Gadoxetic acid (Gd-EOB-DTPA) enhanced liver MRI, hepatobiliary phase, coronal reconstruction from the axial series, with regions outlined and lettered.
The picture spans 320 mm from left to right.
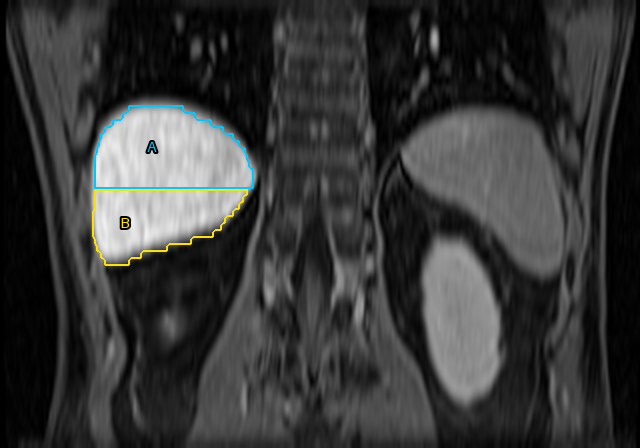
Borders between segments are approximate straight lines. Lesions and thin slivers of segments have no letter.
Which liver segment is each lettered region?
A: segment VII
B: segment VI